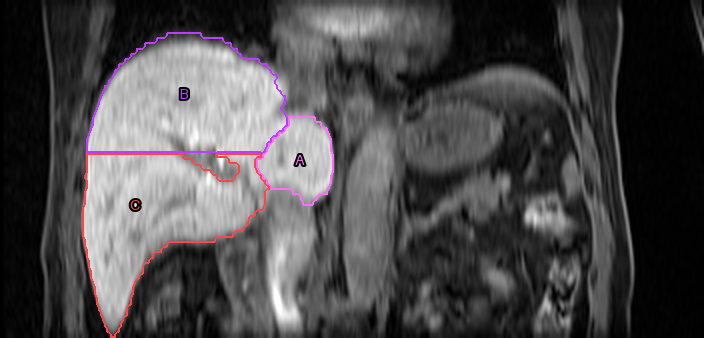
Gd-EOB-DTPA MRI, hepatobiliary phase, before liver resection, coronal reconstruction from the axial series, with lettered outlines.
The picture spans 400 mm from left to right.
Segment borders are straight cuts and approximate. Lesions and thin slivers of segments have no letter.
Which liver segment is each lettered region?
A: segment I (caudate lobe)
B: segment VIII (right anterior section, superior)
C: segment V (right anterior section, inferior)